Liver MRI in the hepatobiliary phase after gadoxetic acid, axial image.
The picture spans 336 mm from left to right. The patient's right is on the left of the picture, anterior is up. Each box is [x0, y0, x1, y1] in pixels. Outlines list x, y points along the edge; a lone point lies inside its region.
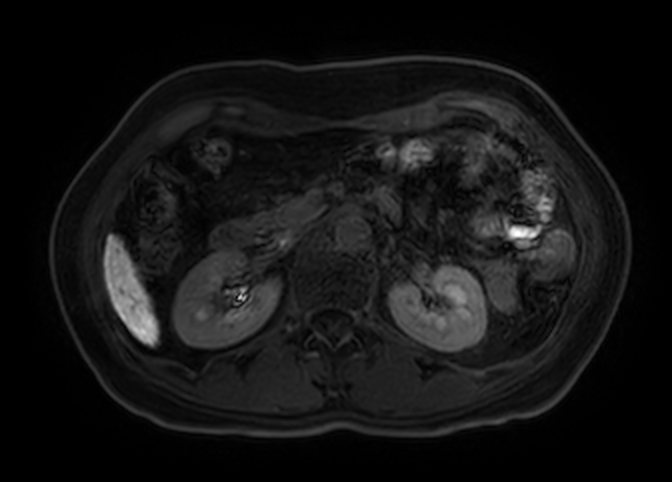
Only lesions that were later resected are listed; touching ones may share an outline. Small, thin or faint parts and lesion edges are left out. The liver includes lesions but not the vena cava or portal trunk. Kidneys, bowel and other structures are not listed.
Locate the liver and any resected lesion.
The liver lies at outline 110,238 121,244 131,264 133,277 147,298 157,328 153,343 142,341 126,325 112,301 104,265 106,244.
No resected lesion lies on this slice.